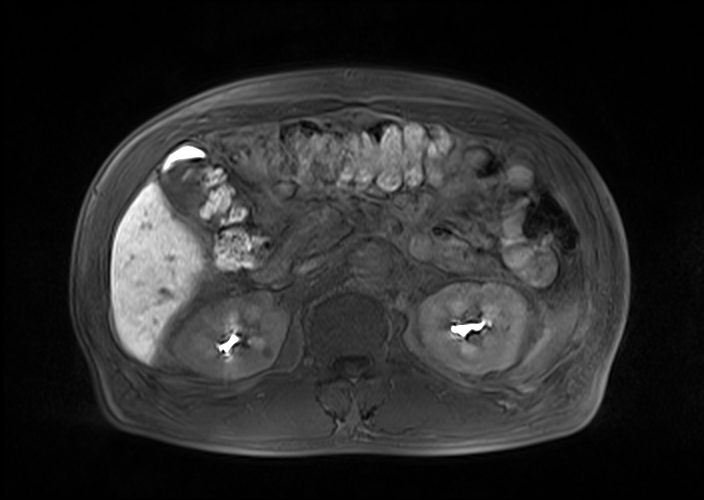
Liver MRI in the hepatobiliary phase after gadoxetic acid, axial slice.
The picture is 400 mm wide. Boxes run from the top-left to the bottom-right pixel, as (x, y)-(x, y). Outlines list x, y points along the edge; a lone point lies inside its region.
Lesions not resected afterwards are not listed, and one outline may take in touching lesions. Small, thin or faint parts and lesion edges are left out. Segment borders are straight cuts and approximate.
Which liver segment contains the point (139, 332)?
Segment VI.
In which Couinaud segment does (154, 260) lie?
Segment V.
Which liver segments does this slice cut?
Segments V and VI.